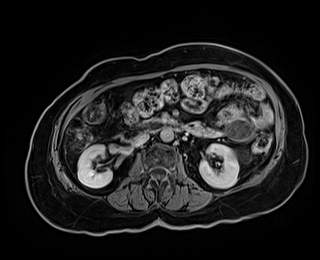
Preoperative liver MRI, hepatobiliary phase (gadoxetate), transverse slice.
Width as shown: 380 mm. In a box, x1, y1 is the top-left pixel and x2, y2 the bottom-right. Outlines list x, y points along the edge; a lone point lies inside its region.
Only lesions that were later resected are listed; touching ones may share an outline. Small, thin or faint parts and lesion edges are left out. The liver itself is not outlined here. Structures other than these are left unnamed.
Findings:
- Right paraspinal muscle group (erector spinae): outline 134,184 141,185 143,187 149,185 153,192 153,199 148,202 148,205 145,209 138,209 131,205 130,209 124,210 113,206 108,201 107,197 109,194 125,188 130,189
- Left paraspinal muscle group (erector spinae): outline 167,186 170,188 175,186 186,187 189,191 210,193 212,198 208,203 194,210 187,209 186,204 183,204 176,210 170,210 166,208 166,204 162,199 162,193